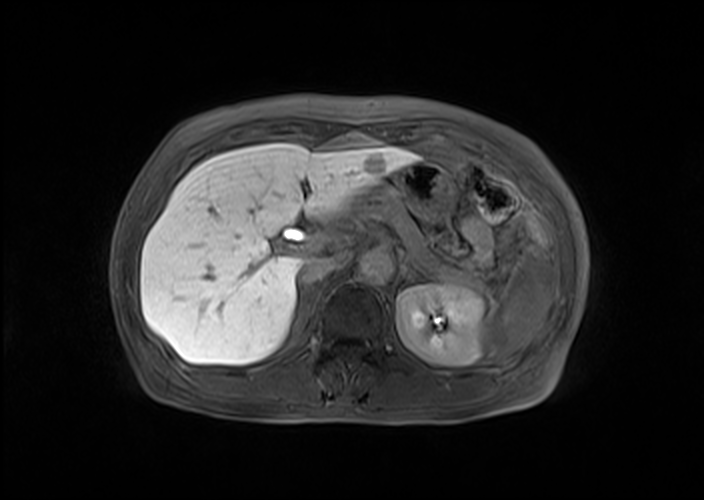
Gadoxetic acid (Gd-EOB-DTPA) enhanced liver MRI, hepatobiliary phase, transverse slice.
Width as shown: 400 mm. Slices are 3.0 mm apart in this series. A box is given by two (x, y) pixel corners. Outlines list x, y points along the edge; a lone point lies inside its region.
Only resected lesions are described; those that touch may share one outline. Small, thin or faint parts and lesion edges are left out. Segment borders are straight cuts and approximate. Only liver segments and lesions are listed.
{"Couinaud segment III": "outline (378, 148) (397, 148) (415, 154) (417, 159) (352, 193) (335, 219) (318, 221) (306, 213) (304, 202) (310, 195) (306, 168) (310, 154) (343, 154)", "Couinaud segment IV": "outline (276, 144) (305, 148) (309, 152) (309, 163) (301, 178) (301, 209) (287, 227) (274, 233) (212, 169) (208, 160) (246, 148)", "Couinaud segment V": "outline (204, 162) (275, 234) (265, 240) (267, 253) (272, 258) (301, 260) (297, 273) (142, 269) (144, 240) (154, 229) (170, 194) (182, 178)", "Couinaud segment VI": "outline (142, 270) (295, 274) (295, 307) (285, 337) (273, 353) (247, 365) (190, 363) (144, 317) (140, 295)"}
No lesion that was later resected is cut by this slice.